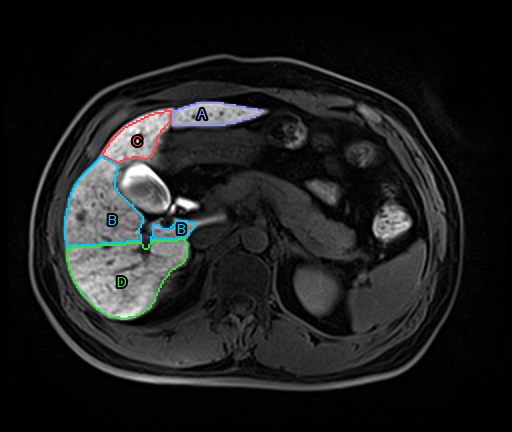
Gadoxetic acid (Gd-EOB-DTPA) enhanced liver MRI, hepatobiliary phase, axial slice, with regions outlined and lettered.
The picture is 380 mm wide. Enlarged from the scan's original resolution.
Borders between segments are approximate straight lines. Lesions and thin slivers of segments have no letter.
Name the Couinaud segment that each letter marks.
A: segment III
B: segment V
C: segment IV
D: segment VI